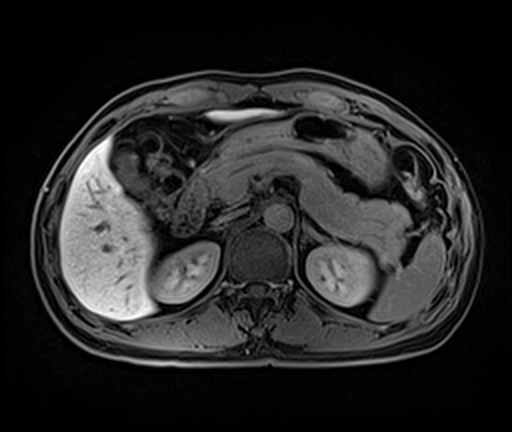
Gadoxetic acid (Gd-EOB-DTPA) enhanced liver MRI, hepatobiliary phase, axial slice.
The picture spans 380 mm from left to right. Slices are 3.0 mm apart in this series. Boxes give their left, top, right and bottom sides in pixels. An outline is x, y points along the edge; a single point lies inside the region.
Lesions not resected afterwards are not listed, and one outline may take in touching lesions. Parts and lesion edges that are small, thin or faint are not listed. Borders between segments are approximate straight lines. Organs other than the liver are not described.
Segment 3 lies at outline (248, 108) (261, 108) (262, 110) (271, 110) (273, 113) (260, 113) (241, 119) (214, 119) (210, 117) (210, 112) (214, 110) (247, 110). Segment 5 is seen at outline (102, 142) (109, 144) (107, 167) (121, 186) (123, 195) (141, 212) (145, 231) (153, 249) (62, 265) (60, 224) (70, 186) (84, 158). Segment 6 is seen at outline (144, 250) (153, 250) (145, 272) (145, 291) (153, 304) (153, 311) (133, 319) (112, 319) (88, 309) (74, 295) (62, 271) (64, 264).
No lesion that was later resected is cut by this slice.